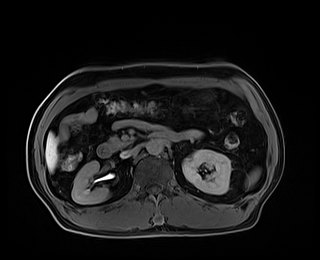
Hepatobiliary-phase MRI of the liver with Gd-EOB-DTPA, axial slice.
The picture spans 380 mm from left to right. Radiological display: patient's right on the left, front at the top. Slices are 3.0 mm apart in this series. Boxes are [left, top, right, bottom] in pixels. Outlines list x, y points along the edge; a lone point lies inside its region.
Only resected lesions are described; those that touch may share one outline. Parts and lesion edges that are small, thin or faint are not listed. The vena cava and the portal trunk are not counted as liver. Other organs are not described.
{"liver": "outline 50,132 52,132 54,134 54,138 56,140 55,146 57,154 57,163 53,172 51,172 49,170 46,160 47,136", "spleen": "outline 255,171 257,171 258,172 258,175 254,180 254,182 253,183 249,184 248,183 248,177 250,176 253,173 253,172 254,172", "right paraspinal musculature": "outline 130,201 147,201 152,204 153,216 148,220 148,225 146,227 139,228 137,226 134,226 126,229 94,227 82,223 80,219 80,213 82,212 106,213 121,207", "left paraspinal musculature": "outline 175,197 188,198 200,205 204,210 218,208 240,210 241,215 234,223 228,225 211,227 180,225 176,227 166,222 158,212 158,205 161,202 172,200"}
No lesion that was later resected is cut by this slice.